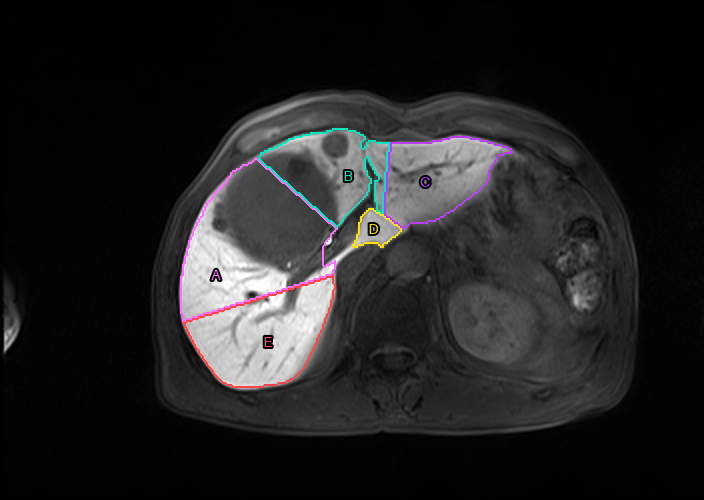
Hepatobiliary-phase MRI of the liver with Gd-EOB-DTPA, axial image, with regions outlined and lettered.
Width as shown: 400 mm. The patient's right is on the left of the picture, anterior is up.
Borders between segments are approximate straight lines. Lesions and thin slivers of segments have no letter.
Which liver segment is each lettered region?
A: segment V
B: segment IV
C: segment III
D: segment I
E: segment VI